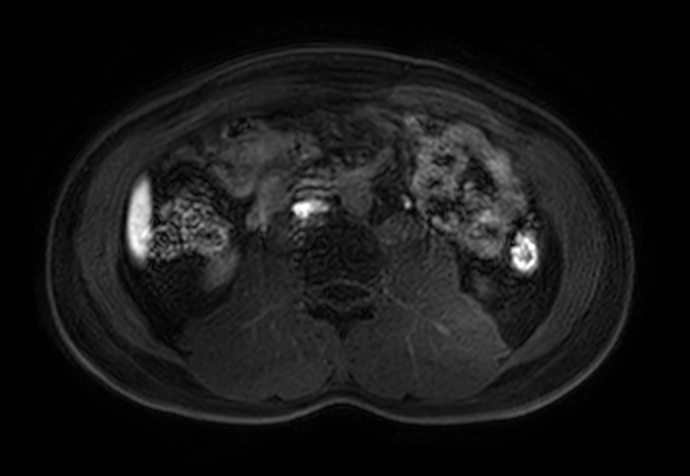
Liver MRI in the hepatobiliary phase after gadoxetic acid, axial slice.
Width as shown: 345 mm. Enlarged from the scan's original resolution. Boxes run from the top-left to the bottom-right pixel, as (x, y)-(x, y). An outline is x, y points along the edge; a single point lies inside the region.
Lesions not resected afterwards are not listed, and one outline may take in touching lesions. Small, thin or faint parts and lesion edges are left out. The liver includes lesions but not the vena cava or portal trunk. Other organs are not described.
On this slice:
- Liver: outline (142, 184) (147, 186) (147, 193) (149, 194) (149, 217) (147, 218) (145, 251) (143, 253) (136, 253) (130, 243) (128, 220) (130, 219) (132, 196) (138, 189) (138, 186)
- Right back muscle group (paraspinal): outline (294, 314) (299, 316) (300, 326) (321, 330) (333, 344) (327, 375) (315, 389) (297, 397) (278, 397) (274, 391) (273, 395) (253, 401) (232, 401) (200, 381) (192, 365) (192, 358) (200, 350) (237, 340) (260, 324)
- Left back muscle group (paraspinal): outline (408, 314) (417, 314) (426, 324) (443, 330) (454, 340) (477, 344) (497, 354) (497, 367) (491, 377) (481, 387) (447, 399) (413, 393) (390, 397) (366, 387) (354, 375) (350, 357) (354, 340) (362, 328) (374, 322) (397, 320)